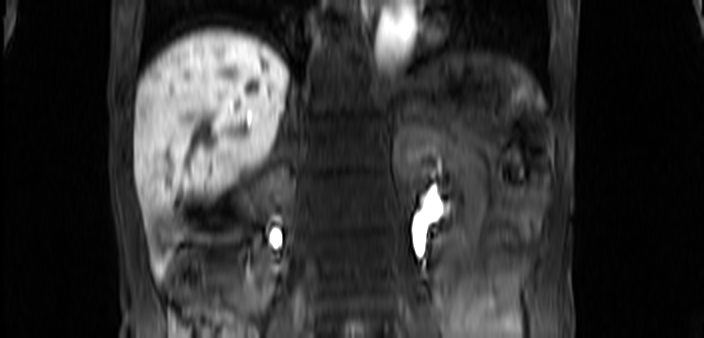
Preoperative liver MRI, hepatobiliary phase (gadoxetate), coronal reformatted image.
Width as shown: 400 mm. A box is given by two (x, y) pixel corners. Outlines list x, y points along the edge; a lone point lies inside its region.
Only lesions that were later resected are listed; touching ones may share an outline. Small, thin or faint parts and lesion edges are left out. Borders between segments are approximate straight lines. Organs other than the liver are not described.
Segment V occupies outline (185, 126) (205, 127) (221, 141) (212, 152) (195, 152) (193, 157) (177, 157) (175, 162) (198, 169) (211, 185) (227, 188) (215, 189) (213, 194) (177, 194) (178, 216) (143, 216) (136, 194) (134, 127). Segment VI lies at outline (180, 211) (185, 212) (183, 220) (187, 225) (179, 246) (175, 249) (175, 257) (167, 265) (161, 283) (155, 284) (148, 238) (154, 238) (156, 233) (150, 226) (144, 225) (144, 217) (178, 217) and outline (206, 127) (275, 127) (275, 141) (264, 163) (241, 168) (232, 184) (211, 184) (198, 168) (176, 162) (177, 158) (193, 158) (195, 153) (212, 153) (220, 146) (222, 138). Segment VII occupies outline (224, 32) (240, 32) (243, 37) (252, 37) (259, 48) (277, 54) (287, 75) (285, 104) (277, 125) (187, 126) (174, 115) (153, 115) (150, 101) (140, 98) (144, 91) (158, 90) (173, 74) (202, 63) (204, 48) (218, 42). Segment VIII: outline (195, 32) (223, 35) (203, 48) (202, 62) (193, 62) (190, 68) (173, 73) (158, 89) (145, 89) (139, 96) (149, 101) (153, 116) (174, 116) (185, 125) (134, 126) (138, 85) (146, 70) (159, 53).